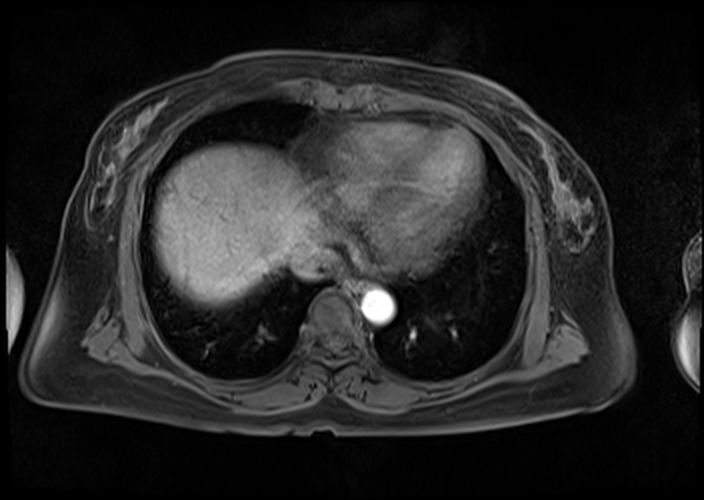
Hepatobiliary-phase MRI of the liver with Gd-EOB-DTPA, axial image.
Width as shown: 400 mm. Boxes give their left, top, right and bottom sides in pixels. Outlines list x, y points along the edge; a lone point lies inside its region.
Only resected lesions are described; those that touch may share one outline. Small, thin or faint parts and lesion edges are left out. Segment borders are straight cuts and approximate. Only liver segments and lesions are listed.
Segment IV (left medial section) is seen at outline (226, 148) (273, 154) (295, 172) (307, 206) (307, 223) (297, 239) (290, 235). Segment VII (right posterior section, superior) is seen at outline (246, 282) (255, 283) (235, 297) (221, 301) (206, 301) (190, 293) (190, 290). Segment VIII (right anterior section, superior) is seen at outline (208, 148) (225, 148) (295, 241) (257, 281) (188, 291) (172, 277) (160, 259) (156, 212) (160, 192) (170, 174) (182, 163) (180, 158).